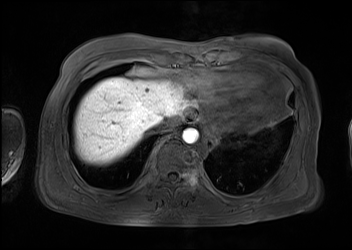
Preoperative liver MRI, hepatobiliary phase (gadoxetate): 6 axial slices through the liver, ordered from head to feet.
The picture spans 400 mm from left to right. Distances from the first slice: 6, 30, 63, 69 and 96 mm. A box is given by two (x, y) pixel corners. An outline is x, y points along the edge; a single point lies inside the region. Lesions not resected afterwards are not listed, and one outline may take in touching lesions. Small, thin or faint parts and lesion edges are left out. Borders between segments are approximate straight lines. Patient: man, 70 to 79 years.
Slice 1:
Cuts segments 2, 4, 7 and 8.
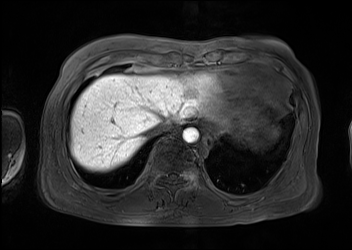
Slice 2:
Cuts segments 2, 4, 7 and 8.
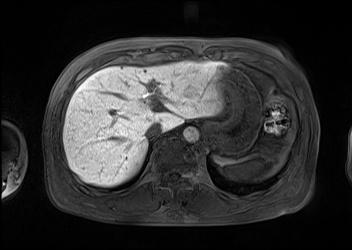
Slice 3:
Cuts segments 1, 2, 4, 7 and 8.
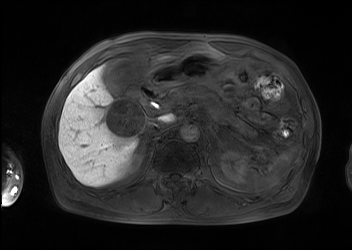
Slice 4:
Cuts segments 1, 5 and 6. Hepatic lesion at (106, 100)-(144, 137), located in segment 5, 46 mm across on this slice, darker than the surrounding parenchyma.
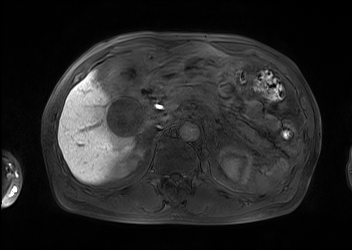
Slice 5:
Cuts segments 5 and 6. Hepatic lesion at (106, 99)-(142, 137), located in segment 5, measuring 46 mm on this slice, hypointense relative to the liver.
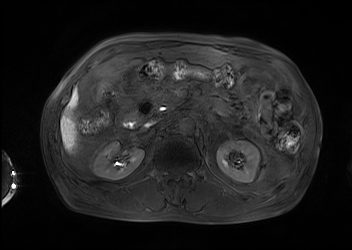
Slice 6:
Cuts the liver.
Impression: hepatic lesion in segment 5, up to 46 mm across; later resected. Histology of the resected specimen: hepatocellular carcinoma.